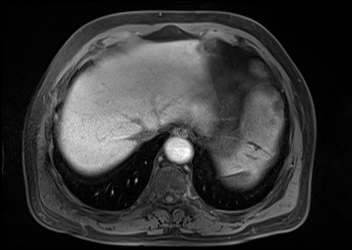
Liver MRI in the hepatobiliary phase after gadoxetic acid: 6 axial images, cranial to caudal.
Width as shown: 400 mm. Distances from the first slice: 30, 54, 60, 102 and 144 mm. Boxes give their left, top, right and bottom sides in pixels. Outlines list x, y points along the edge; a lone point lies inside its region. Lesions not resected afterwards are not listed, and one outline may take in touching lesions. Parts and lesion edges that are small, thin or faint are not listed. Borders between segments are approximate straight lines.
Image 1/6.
Shows segments II, IV, VII and VIII.
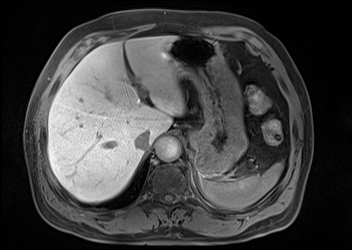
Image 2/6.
Shows segments I, III, IV, VII and VIII.
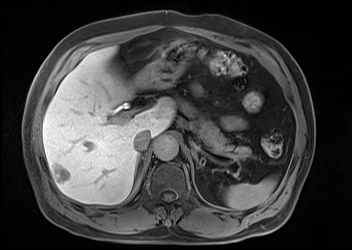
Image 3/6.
Shows segments I, IV, V and VI. Lesion at left=51, top=162, right=70, bottom=184, in segment VI, longest diameter 27 mm here, darker than the surrounding parenchyma.
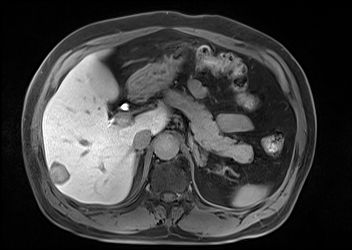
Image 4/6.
Shows segments I, IV, V and VI. Lesion at left=49, top=161, right=70, bottom=185, located in segment VI, 30 mm across on this slice, hypointense relative to the liver.
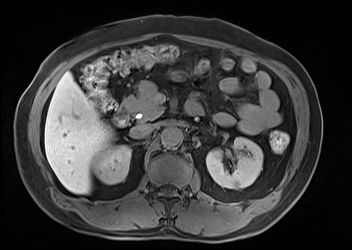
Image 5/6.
Shows segments V and VI.
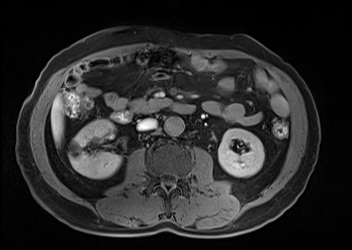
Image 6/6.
Shows the liver.
Summary: lesion in segment VI, up to 30 mm across; later resected.